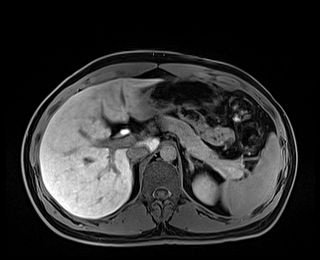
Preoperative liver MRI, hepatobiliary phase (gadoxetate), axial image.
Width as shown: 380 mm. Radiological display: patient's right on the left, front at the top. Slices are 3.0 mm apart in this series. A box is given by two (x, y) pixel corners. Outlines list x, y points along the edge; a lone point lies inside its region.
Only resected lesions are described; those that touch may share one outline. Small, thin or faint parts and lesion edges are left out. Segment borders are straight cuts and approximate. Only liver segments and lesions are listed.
Couinaud segment I is seen at (152, 144). Couinaud segment III is seen at (131, 86). Couinaud segment IV lies at (106, 99). Couinaud segment VII lies at (93, 188). Couinaud segment VIII: (74, 134).